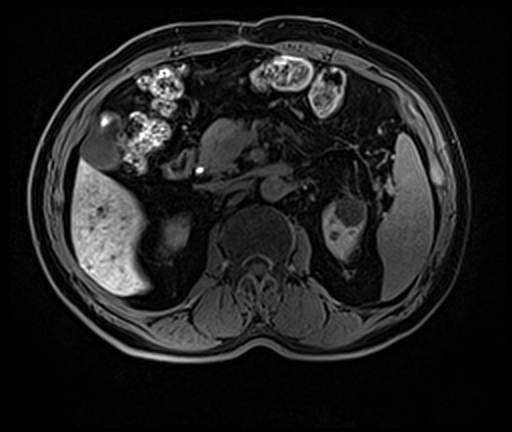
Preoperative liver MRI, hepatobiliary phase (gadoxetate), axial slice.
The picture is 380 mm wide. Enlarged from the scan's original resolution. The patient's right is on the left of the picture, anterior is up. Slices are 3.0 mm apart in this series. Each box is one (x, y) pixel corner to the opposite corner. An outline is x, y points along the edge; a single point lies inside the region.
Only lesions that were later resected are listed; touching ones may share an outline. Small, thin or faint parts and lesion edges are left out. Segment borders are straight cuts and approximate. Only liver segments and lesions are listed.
Segment V is seen at (72, 160) to (141, 233). Segment VI: (72, 226) to (145, 295).